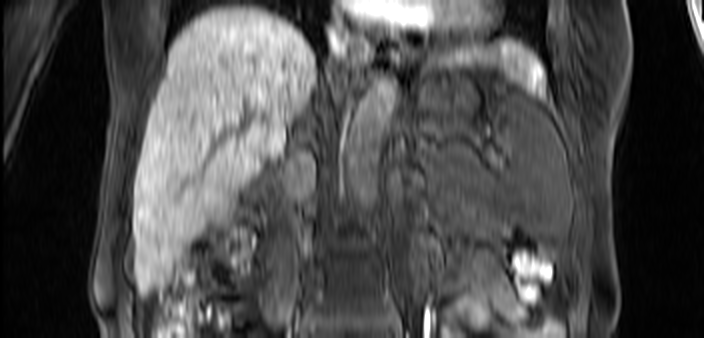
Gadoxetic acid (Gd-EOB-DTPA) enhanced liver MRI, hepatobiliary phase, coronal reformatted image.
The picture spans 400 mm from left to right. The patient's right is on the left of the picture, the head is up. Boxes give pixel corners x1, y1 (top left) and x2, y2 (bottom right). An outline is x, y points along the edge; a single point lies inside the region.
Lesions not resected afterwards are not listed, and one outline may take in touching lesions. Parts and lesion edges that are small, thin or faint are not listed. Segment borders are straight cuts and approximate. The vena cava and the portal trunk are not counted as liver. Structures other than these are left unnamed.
Located structures:
- Liver: box x1=134 y1=5 x2=315 y2=289 and outline 503,42 522,42 541,59 545,70 544,94 531,94 514,73 501,68 498,62 469,62 466,57 458,56 468,53 470,48 500,48
- Spleen: outline 500,85 534,100 561,138 573,191 566,237 547,237 536,225 541,216 469,216 444,184 432,183 428,159 444,153 446,143 467,143 485,174 510,172 508,143 498,135